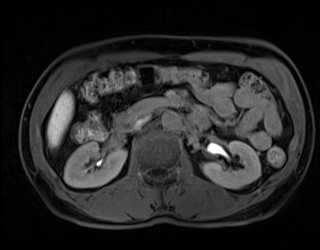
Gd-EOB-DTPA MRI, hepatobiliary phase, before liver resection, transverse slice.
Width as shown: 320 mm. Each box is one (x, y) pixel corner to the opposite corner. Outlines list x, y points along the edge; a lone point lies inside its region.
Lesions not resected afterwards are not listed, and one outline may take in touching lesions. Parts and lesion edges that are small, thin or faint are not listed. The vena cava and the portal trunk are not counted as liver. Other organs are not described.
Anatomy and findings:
- Liver: (47, 88) to (74, 150)
- Right paraspinal muscle group (erector spinae): (89, 188) to (159, 221)
- Left paraspinal muscle group (erector spinae): (168, 185) to (234, 217)
No resected lesion lies on this slice.